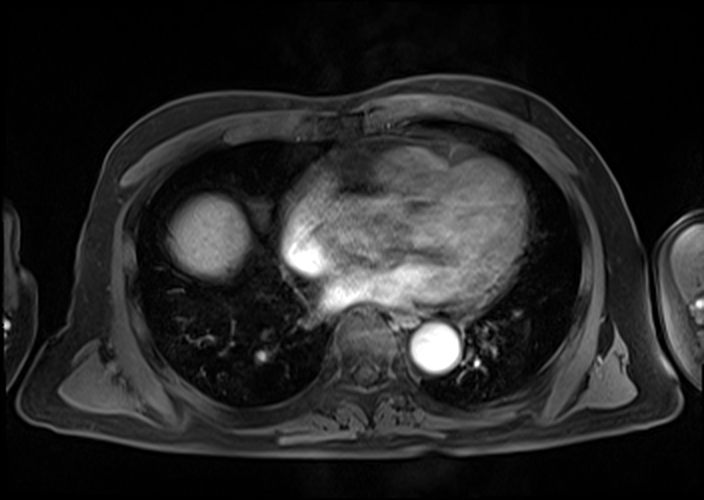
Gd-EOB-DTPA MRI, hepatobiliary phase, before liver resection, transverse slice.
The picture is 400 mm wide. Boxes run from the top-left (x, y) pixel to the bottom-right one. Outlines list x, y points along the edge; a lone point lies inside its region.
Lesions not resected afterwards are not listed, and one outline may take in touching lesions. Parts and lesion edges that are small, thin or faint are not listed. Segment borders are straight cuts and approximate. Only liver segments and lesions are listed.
{"segment 4": "outline 202,198 221,198 237,208 247,228 247,243 172,231 184,208", "segment 8": "outline 172,232 227,240 228,242 239,242 247,245 241,257 225,271 221,273 198,271 178,261 170,245 170,234"}
This slice passes through no resected lesion.